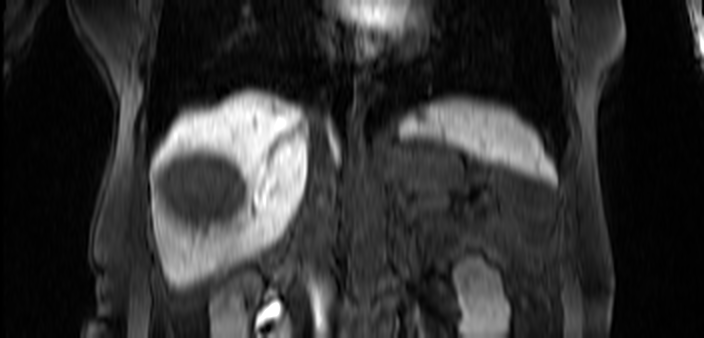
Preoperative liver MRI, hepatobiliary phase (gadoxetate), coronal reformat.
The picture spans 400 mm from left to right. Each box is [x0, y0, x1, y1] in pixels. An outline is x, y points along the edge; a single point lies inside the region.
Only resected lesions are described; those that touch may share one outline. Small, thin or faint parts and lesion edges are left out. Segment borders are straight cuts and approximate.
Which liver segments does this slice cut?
Segments II, III, VI and VII.
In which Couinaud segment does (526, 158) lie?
Segment III (left lateral section, inferior).
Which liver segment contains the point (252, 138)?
Segment VII (right posterior section, superior).
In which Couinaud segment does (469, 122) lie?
Segment II (left lateral section, superior).
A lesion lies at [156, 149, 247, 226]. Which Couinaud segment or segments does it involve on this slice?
Segment VI, extending into segment VII.